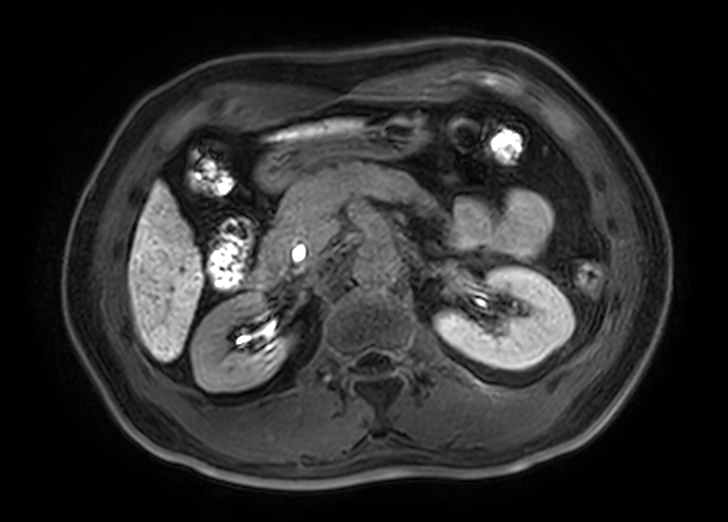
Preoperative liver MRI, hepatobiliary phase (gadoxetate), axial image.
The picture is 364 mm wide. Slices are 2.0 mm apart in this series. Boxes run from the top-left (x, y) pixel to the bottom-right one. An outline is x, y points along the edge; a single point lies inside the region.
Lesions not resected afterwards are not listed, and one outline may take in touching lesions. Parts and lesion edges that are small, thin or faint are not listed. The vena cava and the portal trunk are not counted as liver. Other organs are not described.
The liver lies at box (128, 184) to (201, 359) and point (332, 126). The right paraspinal muscle group lies at (204, 392) to (369, 459). Left paraspinal muscle group: (386, 380) to (545, 447).
No resected lesion lies on this slice.